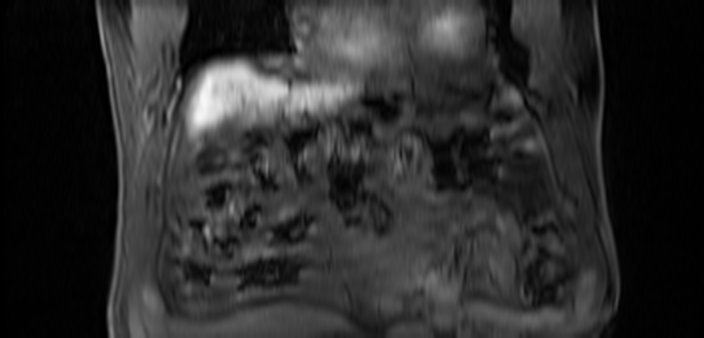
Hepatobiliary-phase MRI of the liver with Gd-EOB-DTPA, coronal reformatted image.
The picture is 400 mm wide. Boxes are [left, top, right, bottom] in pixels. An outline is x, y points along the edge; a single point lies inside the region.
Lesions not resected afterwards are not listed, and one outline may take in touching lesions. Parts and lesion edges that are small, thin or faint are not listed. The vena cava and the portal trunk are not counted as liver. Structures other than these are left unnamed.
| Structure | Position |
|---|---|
| liver | outline 213,63 246,63 255,74 262,74 265,79 278,79 289,90 294,85 332,85 335,79 354,79 357,93 350,99 337,99 334,105 303,105 300,110 279,105 270,115 223,115 221,120 213,120 210,126 195,126 192,101 202,75 |
No resected lesion lies on this slice.